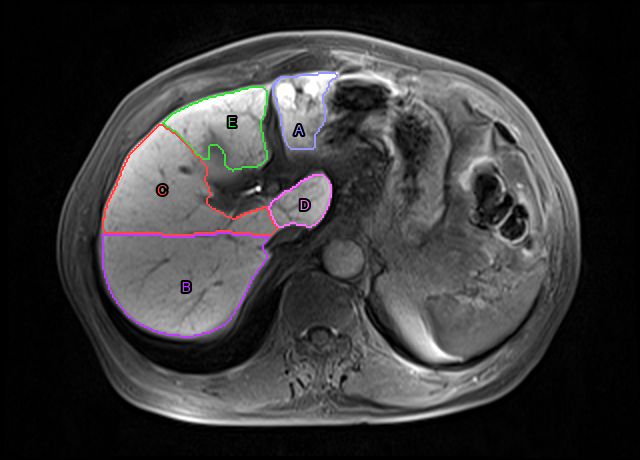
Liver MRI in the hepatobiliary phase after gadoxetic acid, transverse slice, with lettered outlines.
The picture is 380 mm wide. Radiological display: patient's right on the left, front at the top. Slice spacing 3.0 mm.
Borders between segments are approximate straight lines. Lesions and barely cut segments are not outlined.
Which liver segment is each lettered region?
A: segment III
B: segment VI
C: segment V
D: segment I
E: segment IV